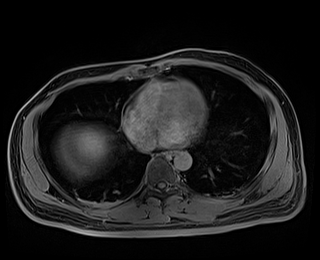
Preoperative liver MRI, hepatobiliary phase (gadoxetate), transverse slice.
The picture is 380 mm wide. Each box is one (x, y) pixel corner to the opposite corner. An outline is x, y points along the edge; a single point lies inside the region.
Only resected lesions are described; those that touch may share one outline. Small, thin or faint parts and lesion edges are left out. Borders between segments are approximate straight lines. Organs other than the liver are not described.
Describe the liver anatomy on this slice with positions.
S8 is seen at (76, 131) to (105, 158).
This slice passes through no resected lesion.